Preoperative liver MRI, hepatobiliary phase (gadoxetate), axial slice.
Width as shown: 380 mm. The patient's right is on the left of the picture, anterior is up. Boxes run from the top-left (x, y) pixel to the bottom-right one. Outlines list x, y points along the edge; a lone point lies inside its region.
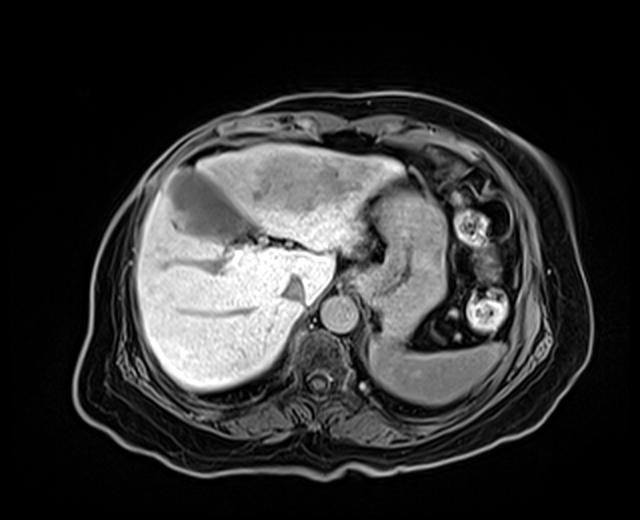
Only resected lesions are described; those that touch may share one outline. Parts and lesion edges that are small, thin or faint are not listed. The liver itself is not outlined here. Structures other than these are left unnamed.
{"spleen": "(370, 344) to (505, 403)", "liver lesion": "(250, 148) to (389, 215); 84 mm across on this slice"}